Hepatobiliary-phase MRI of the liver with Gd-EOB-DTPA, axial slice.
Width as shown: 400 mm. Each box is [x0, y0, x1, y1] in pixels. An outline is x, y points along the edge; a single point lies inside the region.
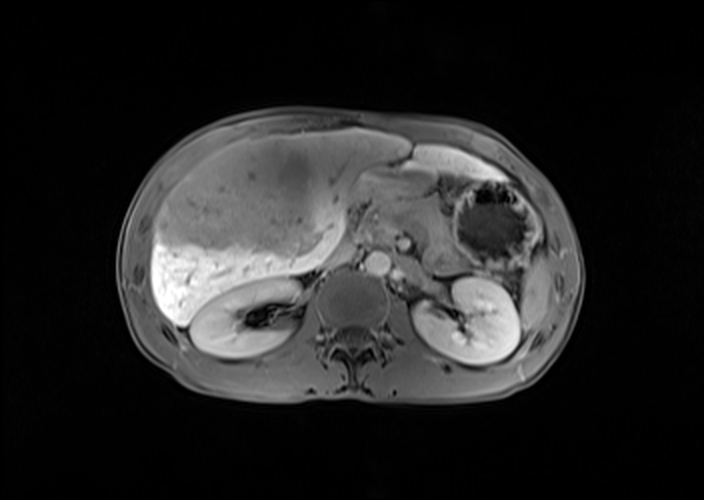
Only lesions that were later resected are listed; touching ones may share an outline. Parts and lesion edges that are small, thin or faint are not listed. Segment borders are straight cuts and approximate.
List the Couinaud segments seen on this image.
Segments III, IV, V and VI.
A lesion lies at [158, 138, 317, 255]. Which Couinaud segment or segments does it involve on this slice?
Segments IV, V and VI.
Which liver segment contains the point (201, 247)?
Segment VI.
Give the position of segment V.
Outline 244,138 267,138 271,144 331,252 325,261 184,179 182,174 186,170 195,168 214,150.
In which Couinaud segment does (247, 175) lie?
Segment V.
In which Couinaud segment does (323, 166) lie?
Segment IV.